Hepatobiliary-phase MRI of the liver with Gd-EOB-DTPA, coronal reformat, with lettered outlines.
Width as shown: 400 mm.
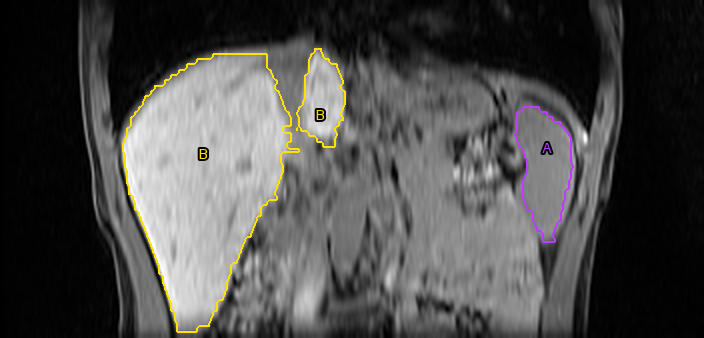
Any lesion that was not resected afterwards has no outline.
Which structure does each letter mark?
A: spleen
B: liver